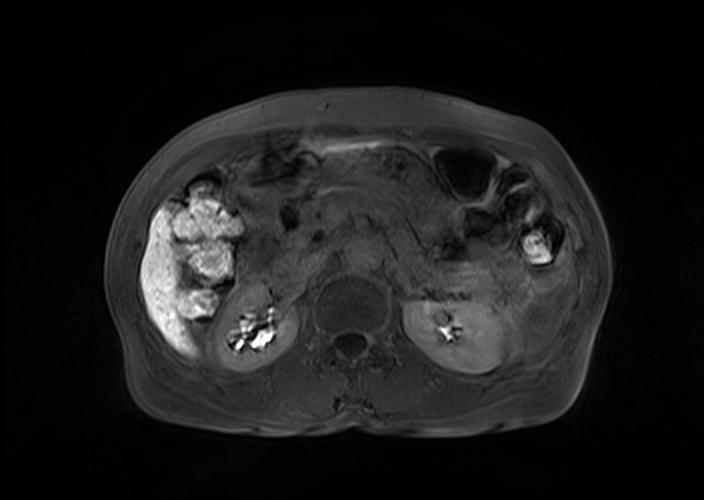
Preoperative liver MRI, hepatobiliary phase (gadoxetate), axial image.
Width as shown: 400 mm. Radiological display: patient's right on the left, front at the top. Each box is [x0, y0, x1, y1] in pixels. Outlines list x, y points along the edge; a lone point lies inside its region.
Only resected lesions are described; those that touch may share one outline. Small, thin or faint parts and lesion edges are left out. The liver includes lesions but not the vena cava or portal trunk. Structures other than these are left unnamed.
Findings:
- Liver: outline 160,206 165,206 171,214 169,237 175,260 175,307 179,319 189,330 197,350 195,355 182,355 166,341 150,315 140,283 142,258 150,241 150,224 and point (331, 147)
- Right back muscle group (paraspinal): (306, 392)
- Left back muscle group (paraspinal): (402, 389)